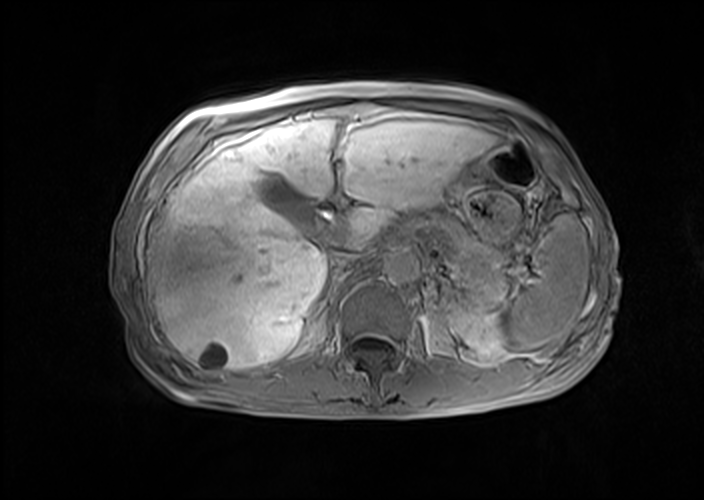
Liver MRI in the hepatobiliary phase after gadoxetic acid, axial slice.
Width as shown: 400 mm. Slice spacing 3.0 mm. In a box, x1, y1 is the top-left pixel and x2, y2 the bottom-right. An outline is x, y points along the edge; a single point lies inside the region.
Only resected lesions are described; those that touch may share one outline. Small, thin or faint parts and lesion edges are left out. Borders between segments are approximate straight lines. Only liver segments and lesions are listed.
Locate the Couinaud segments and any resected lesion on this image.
Segment 1 occupies x1=346 y1=204 x2=393 y2=245. Segment 3 is seen at x1=338 y1=118 x2=499 y2=213. Segment 4 lies at x1=250 y1=118 x2=335 y2=197. Segment 5 is seen at outline 246,142 271,168 262,169 253,178 257,199 281,214 300,240 317,246 325,254 327,263 158,297 152,267 152,240 162,225 164,214 180,188 198,170 218,154. Segment 6 is seen at outline 324,264 327,264 325,281 303,318 295,343 273,363 233,369 200,363 184,355 162,329 156,305 158,298. The liver lesion lies at x1=152 y1=224 x2=239 y2=289, in segment 5, measuring 51 mm on this slice, hypointense to the surrounding liver.